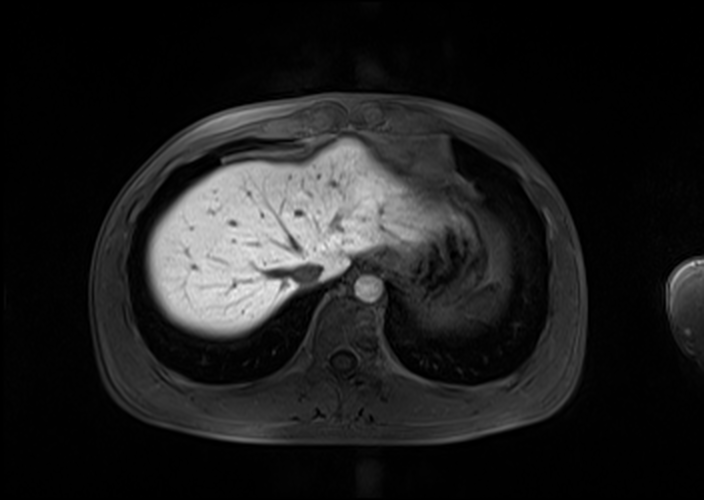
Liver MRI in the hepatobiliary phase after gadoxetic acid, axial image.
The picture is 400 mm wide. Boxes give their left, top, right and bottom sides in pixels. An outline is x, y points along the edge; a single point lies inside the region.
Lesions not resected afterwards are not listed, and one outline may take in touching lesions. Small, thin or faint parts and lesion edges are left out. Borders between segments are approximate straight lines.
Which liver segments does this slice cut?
Segments I, II, IV, VII and VIII.
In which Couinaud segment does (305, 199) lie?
Segment IV.
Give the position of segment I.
Outline (328, 252) (345, 254) (345, 257) (349, 258) (351, 263) (341, 275) (329, 281) (318, 281) (318, 276) (322, 273) (322, 266) (316, 263) (318, 256) (323, 256).